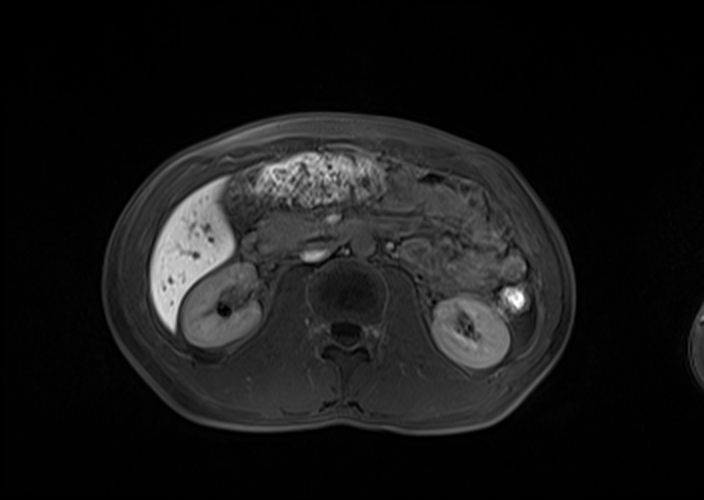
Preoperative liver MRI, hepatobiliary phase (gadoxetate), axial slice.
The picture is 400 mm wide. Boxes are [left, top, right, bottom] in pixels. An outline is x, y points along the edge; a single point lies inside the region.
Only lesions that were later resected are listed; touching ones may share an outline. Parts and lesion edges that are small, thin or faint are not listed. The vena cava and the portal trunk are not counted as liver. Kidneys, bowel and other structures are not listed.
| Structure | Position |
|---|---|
| liver | outline 222,176 227,179 217,201 231,228 233,255 202,275 183,296 177,308 175,333 170,333 160,321 150,293 150,266 156,240 182,200 |
| right paraspinal musculature | (304, 382) |
| left paraspinal musculature | (385, 387) |